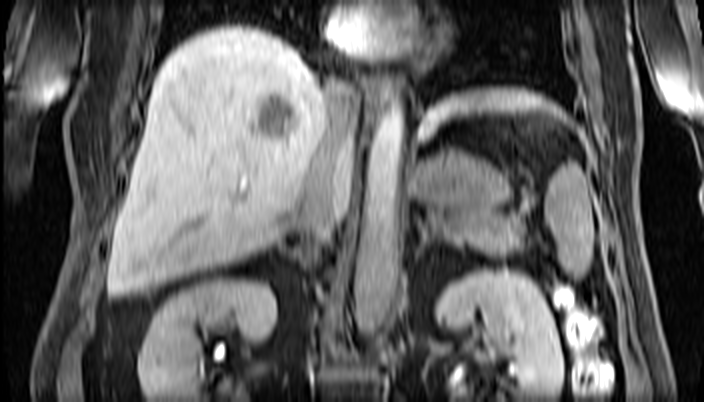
Preoperative liver MRI, hepatobiliary phase (gadoxetate), coronal reformatted image.
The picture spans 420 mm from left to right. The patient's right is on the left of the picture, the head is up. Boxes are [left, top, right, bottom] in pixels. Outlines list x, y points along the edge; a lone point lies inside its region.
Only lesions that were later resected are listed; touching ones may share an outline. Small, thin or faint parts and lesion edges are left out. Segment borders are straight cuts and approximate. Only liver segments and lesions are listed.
{"S1": "(344, 172)", "S2": "outline 453,95 540,95 543,101 551,101 551,104 534,105 532,110 450,110 447,119 439,121 428,140 419,140 420,121 424,116 430,116 440,101 450,101", "S5": "outline 134,166 307,166 307,169 303,172 299,189 292,195 259,195 249,202 252,210 231,210 228,215 195,215 192,220 118,220 124,197 130,189 128,182 134,174", "S6": "outline 295,191 295,204 281,217 281,234 260,250 220,265 197,265 169,275 161,285 108,295 118,221 228,216 231,211 252,211 250,202 259,196 292,196", "S8": "outline 219,30 264,35 265,39 247,48 292,50 301,69 315,81 313,89 321,101 321,134 308,165 134,165 162,66 183,45 203,35 216,35", "hepatic lesion": "[256, 95, 301, 145]; in S8; longest diameter 32 mm here; hypointense to the surrounding liver"}